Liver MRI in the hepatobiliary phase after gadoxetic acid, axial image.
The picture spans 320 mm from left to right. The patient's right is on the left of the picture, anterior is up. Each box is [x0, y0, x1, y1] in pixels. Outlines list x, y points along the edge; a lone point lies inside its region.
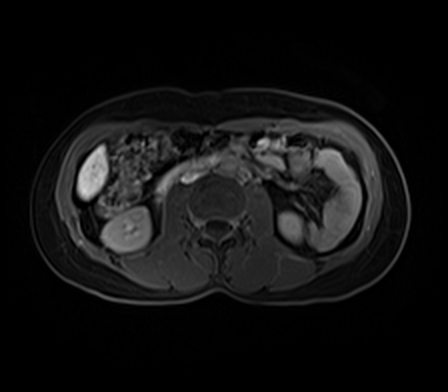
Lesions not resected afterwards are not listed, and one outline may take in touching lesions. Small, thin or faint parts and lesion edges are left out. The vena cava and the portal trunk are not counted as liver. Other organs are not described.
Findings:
- Liver: [78, 146, 107, 197]
- Right back muscle group (paraspinal): [122, 246, 213, 291]
- Left back muscle group (paraspinal): [224, 236, 315, 289]